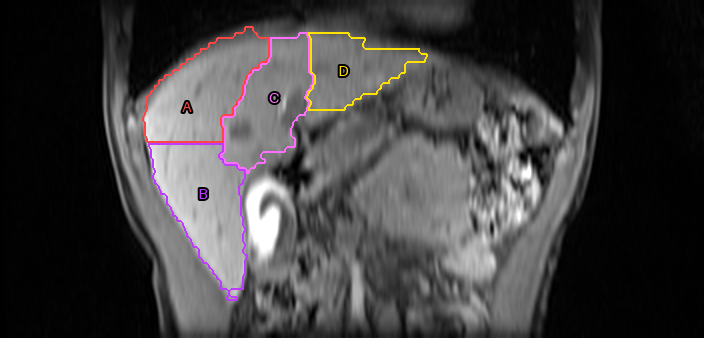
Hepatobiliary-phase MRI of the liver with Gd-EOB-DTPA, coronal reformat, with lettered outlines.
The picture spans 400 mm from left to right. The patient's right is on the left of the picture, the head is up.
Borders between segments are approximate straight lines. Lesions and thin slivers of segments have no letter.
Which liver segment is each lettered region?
A: segment VIII
B: segment V
C: segment IV
D: segment II